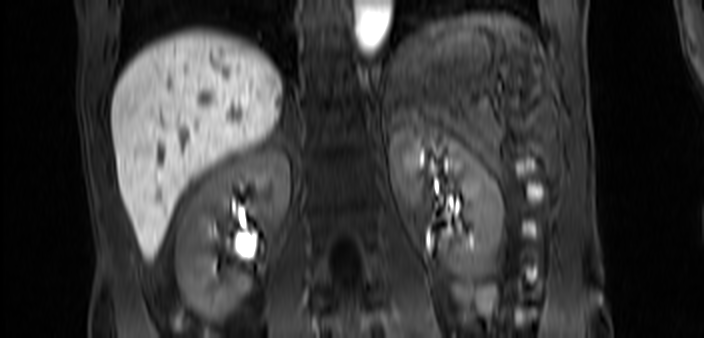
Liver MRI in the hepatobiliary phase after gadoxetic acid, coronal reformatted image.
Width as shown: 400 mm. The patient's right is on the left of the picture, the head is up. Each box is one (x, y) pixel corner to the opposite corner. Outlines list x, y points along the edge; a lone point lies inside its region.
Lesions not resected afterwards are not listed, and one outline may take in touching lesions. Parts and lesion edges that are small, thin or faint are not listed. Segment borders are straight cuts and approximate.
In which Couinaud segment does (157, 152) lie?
S6.
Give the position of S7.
Outline 175,32 224,32 227,37 238,37 241,42 248,42 251,48 257,48 279,75 279,110 112,110 116,85 132,59 151,42 160,42.
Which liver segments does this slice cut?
S6 and S7.
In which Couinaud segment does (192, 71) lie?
S7.
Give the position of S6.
Outline 112,111 279,111 279,114 260,142 225,152 223,157 217,157 208,168 187,180 171,207 157,252 152,258 145,258 140,252 118,183.